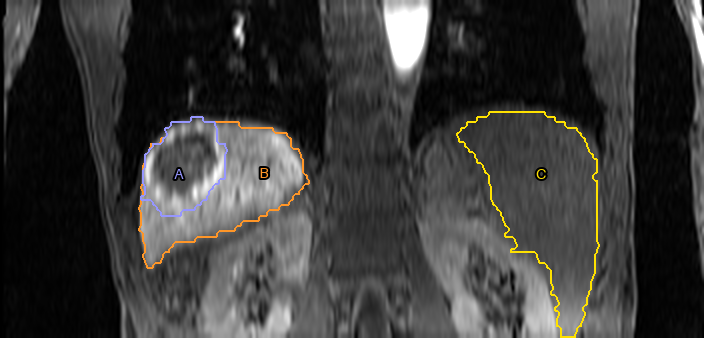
Hepatobiliary-phase MRI of the liver with Gd-EOB-DTPA, coronal reconstruction from the axial series, with regions outlined and lettered.
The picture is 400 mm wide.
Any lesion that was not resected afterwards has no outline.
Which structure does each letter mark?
A: hepatic lesion (later resected)
B: liver
C: spleen